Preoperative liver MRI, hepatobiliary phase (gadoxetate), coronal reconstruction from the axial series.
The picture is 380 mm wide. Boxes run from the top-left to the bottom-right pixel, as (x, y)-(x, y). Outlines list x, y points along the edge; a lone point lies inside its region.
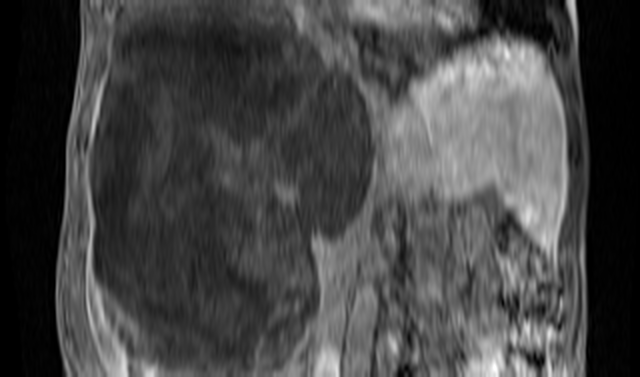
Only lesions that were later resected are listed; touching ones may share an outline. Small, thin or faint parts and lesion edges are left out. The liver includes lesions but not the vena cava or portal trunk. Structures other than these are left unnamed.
{"liver": "box (84, 0)-(569, 376)", "lesion": "box (88, 0)-(383, 376); longest diameter 248 mm here; hypointense to the surrounding liver"}